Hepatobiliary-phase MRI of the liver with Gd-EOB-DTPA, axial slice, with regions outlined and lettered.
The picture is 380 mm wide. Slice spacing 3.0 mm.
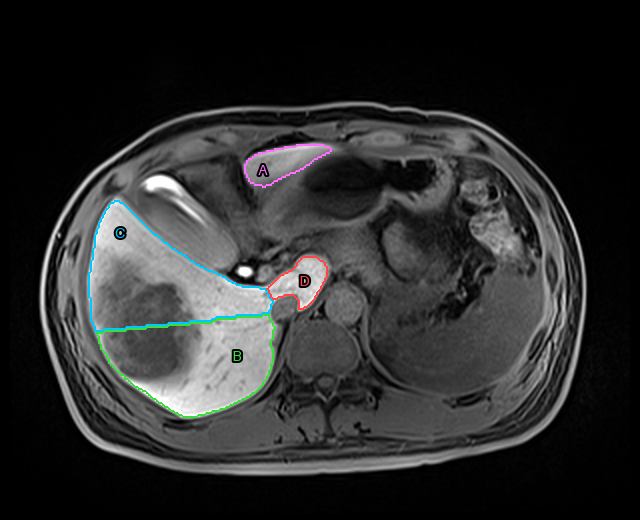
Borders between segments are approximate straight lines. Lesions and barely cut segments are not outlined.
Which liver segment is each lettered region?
A: S3
B: S6
C: S5
D: S1